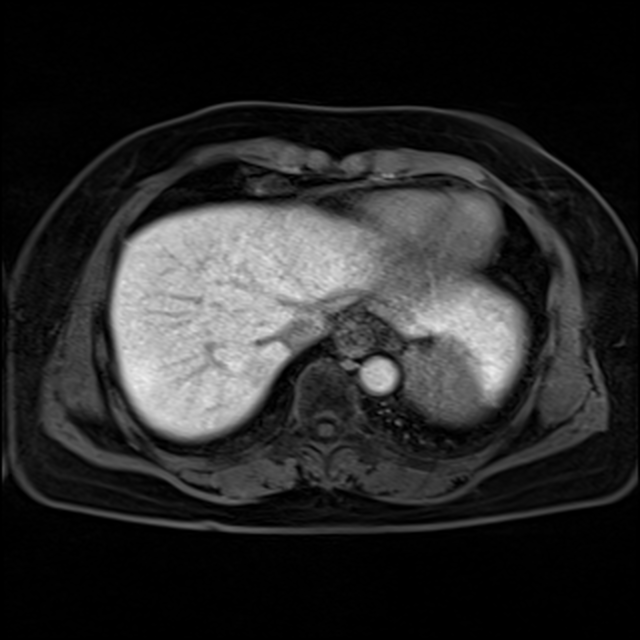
Preoperative liver MRI, hepatobiliary phase (gadoxetate), axial slice.
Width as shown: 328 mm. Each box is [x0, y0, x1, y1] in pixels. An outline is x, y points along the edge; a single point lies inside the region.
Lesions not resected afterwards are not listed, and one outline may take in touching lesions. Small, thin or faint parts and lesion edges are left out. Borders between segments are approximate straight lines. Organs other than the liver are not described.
Segment II (left lateral section, superior) lies at (353, 259) and (485, 326). Segment IV (left medial section) lies at (272, 247). Segment VII (right posterior section, superior) lies at (194, 399). Segment VIII (right anterior section, superior) lies at (165, 303).
No resected lesion lies on this slice.